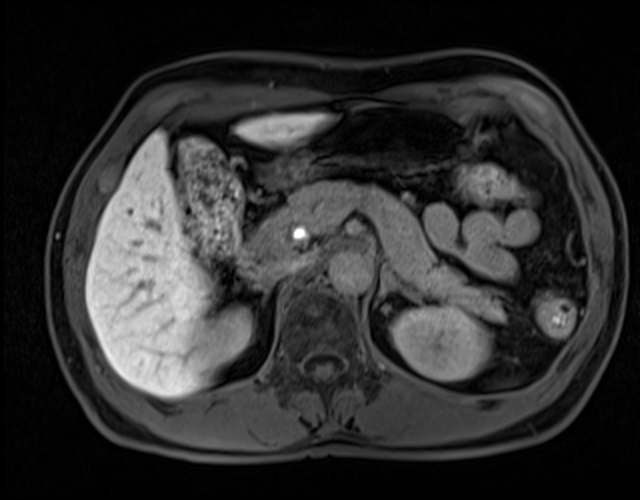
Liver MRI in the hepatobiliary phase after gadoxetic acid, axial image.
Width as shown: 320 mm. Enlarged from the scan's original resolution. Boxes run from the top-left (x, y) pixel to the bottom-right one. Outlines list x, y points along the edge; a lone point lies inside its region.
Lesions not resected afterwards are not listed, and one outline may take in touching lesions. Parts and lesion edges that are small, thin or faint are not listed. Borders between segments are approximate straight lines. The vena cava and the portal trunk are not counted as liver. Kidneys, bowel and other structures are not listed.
Liver: outline 154,128 169,136 187,249 211,282 209,303 189,336 189,355 205,389 179,399 154,397 126,381 104,357 86,307 86,276 96,243 96,224 134,154 and outline 288,110 319,110 320,112 327,112 328,114 337,116 337,123 329,129 320,131 317,135 304,137 303,139 298,139 287,145 250,143 247,139 242,139 230,129 232,124 247,120 256,114 265,114 266,112 287,112. Right paraspinal muscle group: outline 302,392 313,392 319,398 325,421 318,429 305,415 298,415 295,419 305,428 307,437 279,449 212,445 166,429 170,414 270,396 277,396 279,405 289,408. Left paraspinal muscle group: outline 386,384 434,404 486,414 503,412 505,421 493,429 433,445 390,445 377,437 364,437 355,419 340,423 334,413 334,398 342,390 359,392 369,408.
This slice passes through no resected lesion.